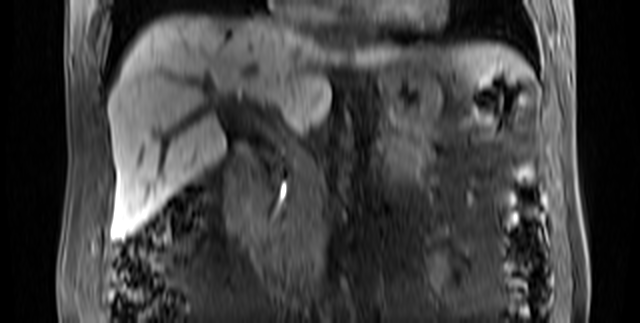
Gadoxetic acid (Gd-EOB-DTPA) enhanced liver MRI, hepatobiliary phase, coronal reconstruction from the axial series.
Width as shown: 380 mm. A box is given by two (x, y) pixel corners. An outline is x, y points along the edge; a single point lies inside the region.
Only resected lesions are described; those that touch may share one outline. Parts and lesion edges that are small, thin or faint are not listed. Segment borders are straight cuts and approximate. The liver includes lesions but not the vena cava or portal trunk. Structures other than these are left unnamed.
The liver occupies outline (177, 10) (284, 25) (304, 40) (316, 40) (324, 50) (342, 50) (345, 56) (367, 45) (386, 45) (397, 54) (384, 65) (353, 65) (351, 60) (314, 65) (329, 82) (331, 99) (327, 114) (308, 130) (293, 130) (268, 95) (209, 100) (207, 109) (225, 137) (223, 155) (173, 191) (136, 231) (111, 241) (116, 162) (108, 102) (142, 31).
No resected lesion lies on this slice.